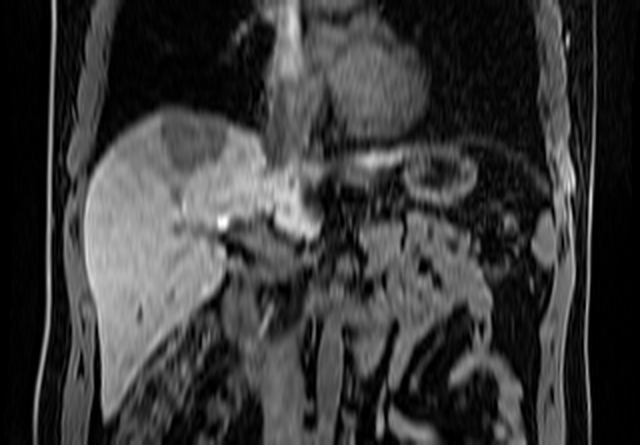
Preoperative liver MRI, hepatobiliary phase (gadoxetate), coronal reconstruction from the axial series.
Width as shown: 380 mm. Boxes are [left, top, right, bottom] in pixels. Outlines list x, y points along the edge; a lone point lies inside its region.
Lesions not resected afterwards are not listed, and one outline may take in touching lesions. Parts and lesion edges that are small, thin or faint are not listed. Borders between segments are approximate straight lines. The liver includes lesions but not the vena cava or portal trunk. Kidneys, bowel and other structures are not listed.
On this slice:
- Liver: outline 161,106 228,116 232,126 259,142 268,171 316,162 321,175 309,195 319,226 314,237 295,237 277,227 262,206 245,221 215,221 223,254 217,286 167,330 106,418 98,309 84,251 86,203 96,168 110,147 123,131 and outline 363,152 406,152 407,155 391,161 388,166 363,166 358,160
- Spleen: outline 538,223 551,223 551,231 553,233 553,261 549,264 548,267 542,266 542,264 538,261 534,251 534,239 538,236 540,231
- Hepatic lesion: outline 165,111 206,111 209,116 228,116 231,122 229,145 223,153 225,160 216,166 203,166 195,173 195,180 186,186 172,170 158,140 158,117; lying in segment VIII; 49 mm across on this slice; darker than the surrounding parenchyma